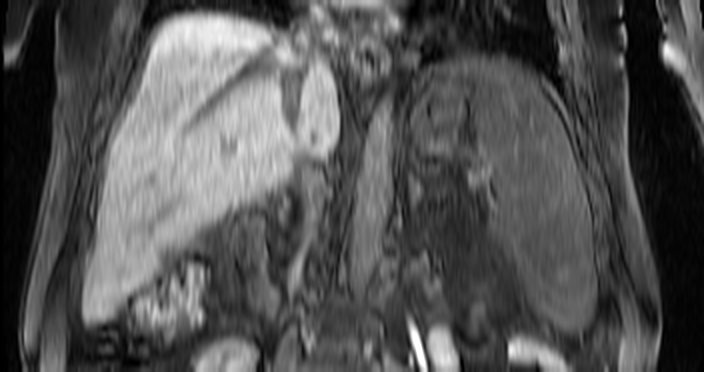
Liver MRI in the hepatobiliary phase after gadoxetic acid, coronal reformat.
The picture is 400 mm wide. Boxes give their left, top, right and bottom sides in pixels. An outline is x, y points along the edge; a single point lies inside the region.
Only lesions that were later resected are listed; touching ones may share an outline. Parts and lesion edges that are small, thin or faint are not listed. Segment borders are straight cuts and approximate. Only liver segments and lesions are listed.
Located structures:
- Segment I: outline (315, 52) (329, 59) (335, 77) (339, 138) (326, 162) (301, 162) (298, 156) (288, 155) (280, 123) (285, 117) (291, 132) (298, 132) (300, 82) (308, 65) (316, 62)
- Segment V: outline (197, 110) (286, 110) (279, 132) (293, 161) (285, 190) (269, 191) (260, 202) (227, 202) (216, 220) (199, 220) (210, 213) (212, 193) (230, 181) (218, 168) (190, 167) (208, 120)
- Segment VI: outline (127, 110) (206, 116) (189, 167) (218, 169) (229, 184) (211, 193) (209, 213) (197, 216) (209, 225) (197, 228) (192, 243) (175, 243) (161, 271) (129, 284) (115, 297) (117, 306) (105, 309) (106, 319) (83, 319) (108, 152)
- Segment VII: outline (135, 98) (137, 99) (201, 99) (201, 103) (200, 104) (159, 104) (157, 106) (157, 109) (130, 109) (132, 100) and outline (286, 41) (295, 42) (295, 45) (289, 45) (287, 47) (289, 52) (299, 53) (299, 56) (295, 59) (297, 65) (296, 69) (291, 69) (288, 63) (281, 63) (278, 57) (270, 56) (270, 53) (274, 52) (277, 46) (285, 46)
- Segment VIII: outline (203, 6) (213, 12) (244, 12) (285, 36) (285, 45) (269, 53) (287, 64) (285, 109) (158, 109) (204, 100) (136, 97) (139, 87) (160, 85) (142, 77) (150, 47) (168, 18) (200, 12)
No lesion that was later resected is cut by this slice.